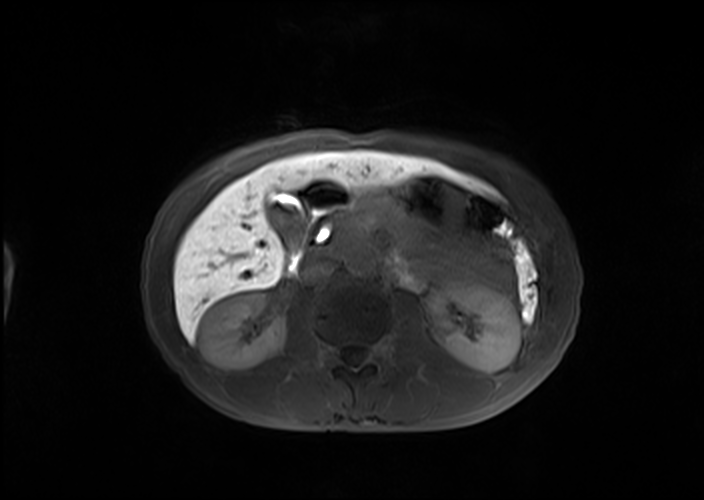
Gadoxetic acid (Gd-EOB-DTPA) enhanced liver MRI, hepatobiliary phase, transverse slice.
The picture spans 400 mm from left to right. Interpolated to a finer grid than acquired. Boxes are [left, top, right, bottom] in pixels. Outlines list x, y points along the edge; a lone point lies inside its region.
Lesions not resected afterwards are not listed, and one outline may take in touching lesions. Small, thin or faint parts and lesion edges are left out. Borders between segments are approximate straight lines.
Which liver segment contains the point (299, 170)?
Segment IV.
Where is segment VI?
Outline 178,250 195,250 285,265 281,277 273,285 238,291 218,299 201,318 193,337 186,337 178,321 174,301.
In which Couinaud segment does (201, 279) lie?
Segment VI.
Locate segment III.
Outline 316,152 379,152 398,156 421,156 483,182 491,188 491,195 482,195 455,181 435,175 410,177 391,185 344,183 331,177 318,179.
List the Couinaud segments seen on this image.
Segments III, IV, V and VI.